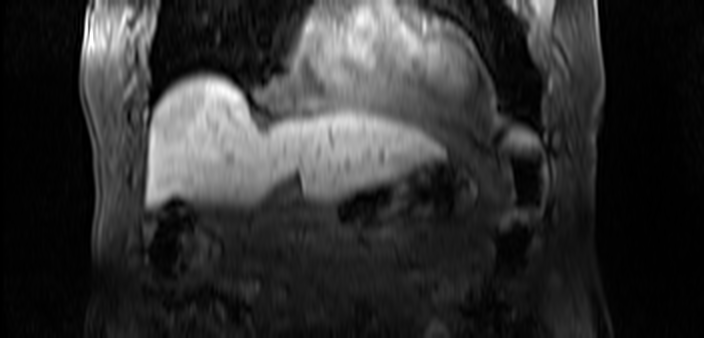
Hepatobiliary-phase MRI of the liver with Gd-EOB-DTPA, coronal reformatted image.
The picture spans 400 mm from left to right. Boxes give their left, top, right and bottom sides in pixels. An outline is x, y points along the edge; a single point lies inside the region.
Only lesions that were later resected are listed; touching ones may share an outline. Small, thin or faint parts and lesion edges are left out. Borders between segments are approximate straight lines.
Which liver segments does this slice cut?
Segments II, III and IV.
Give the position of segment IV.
Outline (191, 79) (222, 79) (231, 85) (259, 132) (301, 116) (370, 111) (389, 117) (389, 135) (364, 142) (312, 173) (293, 173) (252, 205) (213, 205) (186, 194) (157, 194) (149, 200) (152, 122) (168, 96).
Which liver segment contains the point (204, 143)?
Segment IV.
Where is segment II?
Outline (390, 117) (392, 121) (406, 121) (409, 127) (418, 127) (419, 130) (424, 132) (427, 137) (432, 137) (435, 143) (439, 143) (439, 146) (365, 147) (364, 143) (374, 143) (377, 137) (388, 137) (390, 135).
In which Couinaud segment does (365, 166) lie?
Segment III.